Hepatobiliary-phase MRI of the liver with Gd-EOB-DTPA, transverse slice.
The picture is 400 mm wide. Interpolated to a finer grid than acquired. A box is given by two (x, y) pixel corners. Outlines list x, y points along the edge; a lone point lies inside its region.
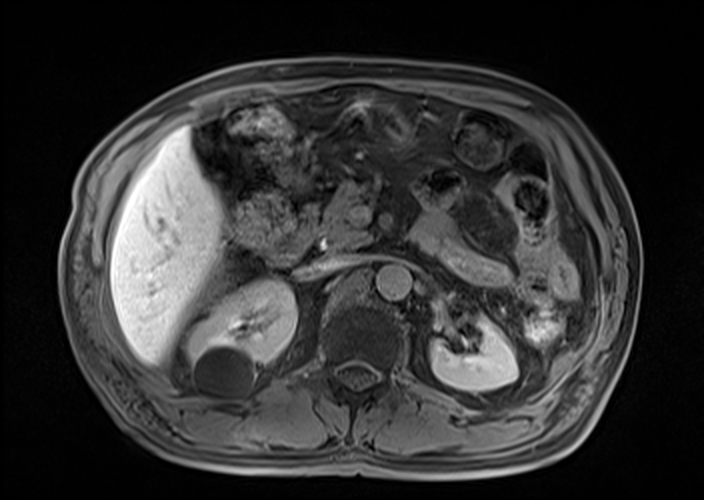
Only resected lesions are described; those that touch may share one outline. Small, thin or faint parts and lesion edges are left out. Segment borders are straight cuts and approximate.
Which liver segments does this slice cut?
Segments V and VI.
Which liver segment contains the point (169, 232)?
Segment V.
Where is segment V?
Outline (178, 130) (187, 132) (189, 149) (199, 175) (211, 188) (221, 210) (217, 245) (209, 269) (201, 281) (110, 281) (112, 252) (128, 198) (140, 176) (158, 155) (162, 142).
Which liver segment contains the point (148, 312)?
Segment VI.
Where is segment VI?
Outline (110, 282) (201, 282) (179, 312) (161, 359) (144, 363) (134, 357) (118, 321).